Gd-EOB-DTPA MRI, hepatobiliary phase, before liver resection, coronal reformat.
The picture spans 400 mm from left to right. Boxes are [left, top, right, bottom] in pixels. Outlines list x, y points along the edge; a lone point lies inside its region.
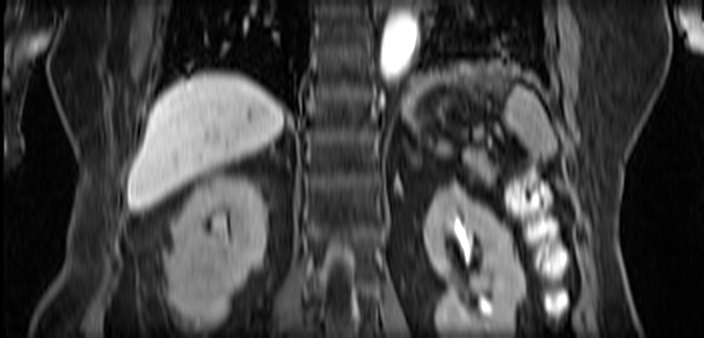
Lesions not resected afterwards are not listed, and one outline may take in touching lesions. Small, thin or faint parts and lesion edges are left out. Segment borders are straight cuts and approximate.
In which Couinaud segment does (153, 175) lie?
S6.
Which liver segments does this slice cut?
S6 and S7.
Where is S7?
Outline 195,74 232,74 235,79 248,79 251,85 261,85 273,104 281,107 283,130 277,141 268,142 258,152 140,152 148,117 156,101 177,79 192,79.